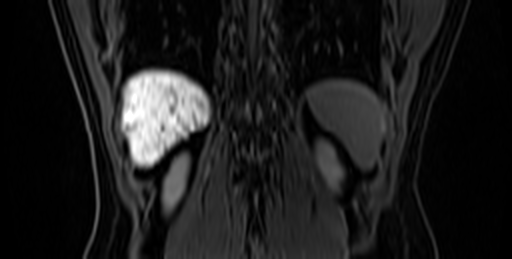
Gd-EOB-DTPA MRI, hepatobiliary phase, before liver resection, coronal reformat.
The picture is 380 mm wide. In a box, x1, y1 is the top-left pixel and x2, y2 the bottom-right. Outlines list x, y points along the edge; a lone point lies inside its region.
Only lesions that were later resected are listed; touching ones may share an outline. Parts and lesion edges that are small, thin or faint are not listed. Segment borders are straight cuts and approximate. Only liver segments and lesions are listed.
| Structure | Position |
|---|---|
| segment VI (right posterior section, inferior) | outline 124,119 204,119 205,122 194,131 184,131 153,163 136,163 132,159 130,140 124,130 |
| segment VII (right posterior section, superior) | outline 147,70 168,70 171,74 182,74 188,82 198,86 207,99 207,118 124,118 124,91 131,78 137,74 144,74 |
This slice passes through no resected lesion.